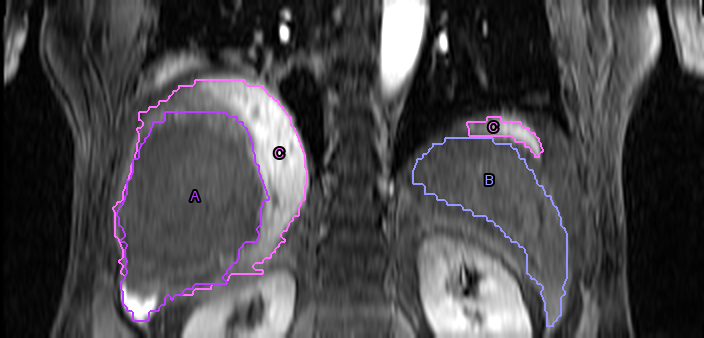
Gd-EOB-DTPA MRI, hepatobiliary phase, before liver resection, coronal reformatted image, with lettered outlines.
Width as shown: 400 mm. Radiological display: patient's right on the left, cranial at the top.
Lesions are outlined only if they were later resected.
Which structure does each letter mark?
A: focal liver lesion (later resected)
B: spleen
C: liver